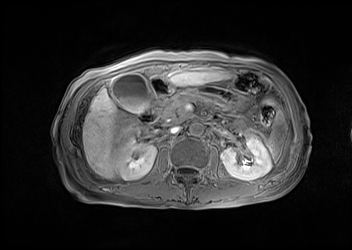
Gd-EOB-DTPA MRI, hepatobiliary phase, before liver resection, transverse slice.
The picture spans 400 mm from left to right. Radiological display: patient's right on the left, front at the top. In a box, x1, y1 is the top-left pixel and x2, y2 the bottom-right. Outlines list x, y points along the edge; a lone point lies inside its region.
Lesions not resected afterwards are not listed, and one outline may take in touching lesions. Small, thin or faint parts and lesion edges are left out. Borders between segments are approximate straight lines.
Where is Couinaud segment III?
Outline 185,71 224,71 230,75 230,77 184,86 177,85 170,80 170,78 175,74.
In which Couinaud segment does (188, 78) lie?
Couinaud segment III.
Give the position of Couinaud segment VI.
Outline 115,145 116,145 114,149 115,176 108,178 98,174 90,166 86,158 85,151.
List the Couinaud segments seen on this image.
Couinaud segments III, V and VI.